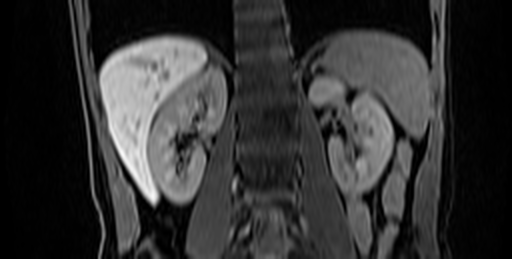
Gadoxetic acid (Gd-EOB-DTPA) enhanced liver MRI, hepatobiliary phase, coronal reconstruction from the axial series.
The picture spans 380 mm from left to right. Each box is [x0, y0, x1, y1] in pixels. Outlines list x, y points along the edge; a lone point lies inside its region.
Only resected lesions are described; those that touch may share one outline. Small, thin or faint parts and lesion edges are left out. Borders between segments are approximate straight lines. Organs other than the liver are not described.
{"segment VI (right posterior section, inferior)": "outline 104,97 163,97 149,122 145,142 145,156 157,195 155,201 150,201 142,193 118,152 118,146 110,132", "segment VII (right posterior section, superior)": "outline 153,36 188,36 190,40 198,40 205,53 205,63 198,72 187,76 166,96 103,96 100,74 108,57 116,49 132,45 135,40 151,40"}
No lesion that was later resected is cut by this slice.